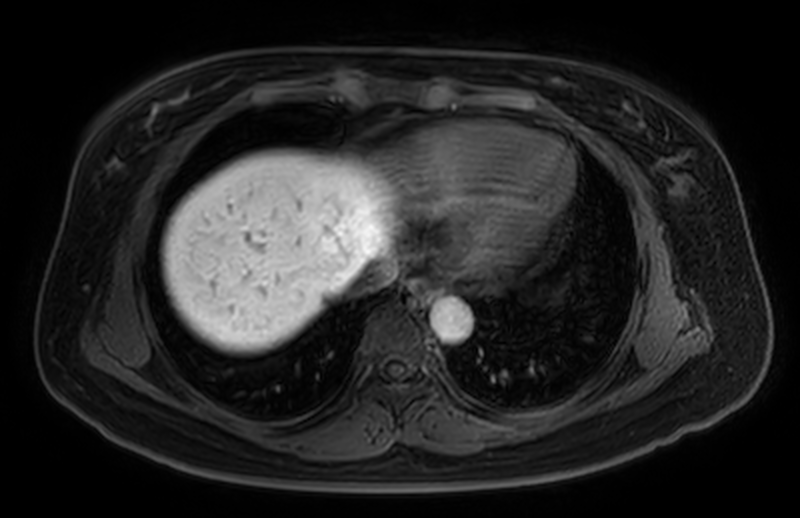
Gd-EOB-DTPA MRI, hepatobiliary phase, before liver resection, axial image.
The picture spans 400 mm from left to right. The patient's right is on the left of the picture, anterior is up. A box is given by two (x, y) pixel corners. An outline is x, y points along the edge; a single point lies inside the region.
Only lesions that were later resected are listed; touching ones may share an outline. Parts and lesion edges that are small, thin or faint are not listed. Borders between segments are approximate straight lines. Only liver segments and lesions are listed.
Couinaud segment II is seen at outline (358, 166) (369, 170) (381, 182) (385, 190) (387, 221) (385, 222) (385, 241) (381, 247) (376, 247) (372, 218). Couinaud segment IV is seen at outline (266, 152) (301, 152) (357, 166) (377, 248) (357, 269) (198, 189) (228, 166). Couinaud segment VII: outline (302, 302) (319, 302) (319, 307) (291, 335) (253, 351) (222, 347) (202, 337) (188, 321) (234, 310). Couinaud segment VIII is seen at outline (196, 190) (275, 226) (353, 268) (355, 273) (321, 301) (234, 309) (186, 319) (168, 287) (164, 244) (176, 210).
This slice passes through no resected lesion.